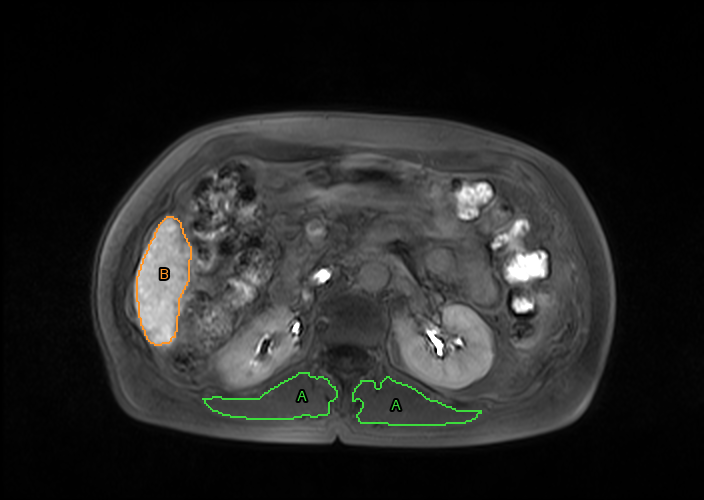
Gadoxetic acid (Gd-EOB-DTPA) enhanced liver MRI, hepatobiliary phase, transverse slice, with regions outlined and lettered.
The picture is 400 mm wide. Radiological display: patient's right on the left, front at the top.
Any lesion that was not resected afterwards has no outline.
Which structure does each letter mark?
A: paraspinal musculature
B: liver